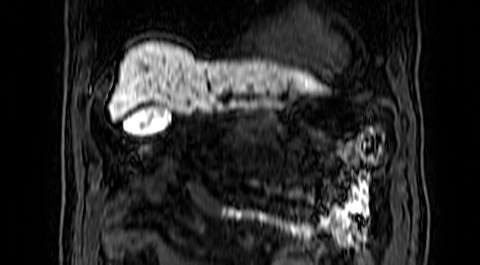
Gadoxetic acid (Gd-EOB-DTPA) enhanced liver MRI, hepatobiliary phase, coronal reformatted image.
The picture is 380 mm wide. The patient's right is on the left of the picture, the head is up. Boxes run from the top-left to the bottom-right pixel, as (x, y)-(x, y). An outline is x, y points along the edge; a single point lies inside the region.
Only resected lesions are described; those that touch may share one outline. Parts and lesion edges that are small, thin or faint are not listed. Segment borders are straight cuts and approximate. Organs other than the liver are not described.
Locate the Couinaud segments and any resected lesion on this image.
Segment II (left lateral section, superior): (200, 58)-(324, 90). Segment III (left lateral section, inferior) occupies (198, 91)-(313, 113). Segment IV (left medial section): (124, 43)-(202, 113). Segment V (right anterior section, inferior) lies at (110, 96)-(133, 118). Segment VIII (right anterior section, superior): outline (126, 58) (126, 62) (124, 63) (124, 65) (126, 66) (125, 68) (126, 72) (124, 73) (125, 80) (123, 87) (127, 91) (127, 95) (115, 95) (115, 93) (121, 87) (122, 66) (124, 61) (126, 60).
No resected lesion lies on this slice.